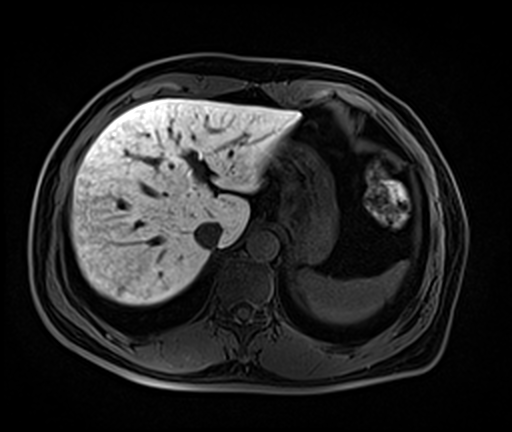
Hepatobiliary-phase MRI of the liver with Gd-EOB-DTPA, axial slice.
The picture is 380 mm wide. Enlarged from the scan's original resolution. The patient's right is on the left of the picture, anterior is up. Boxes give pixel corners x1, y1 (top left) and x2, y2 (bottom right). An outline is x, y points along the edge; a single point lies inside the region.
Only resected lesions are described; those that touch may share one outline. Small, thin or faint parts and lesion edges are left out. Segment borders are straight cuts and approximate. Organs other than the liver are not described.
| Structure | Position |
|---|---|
| S1 | outline 224,192 237,194 245,198 249,204 249,217 239,237 233,243 220,247 218,245 218,240 222,235 220,224 215,221 206,221 204,216 206,215 208,202 214,196 |
| S3 | outline 170,100 207,100 236,106 261,106 297,112 299,117 277,138 261,168 259,185 253,191 230,191 214,181 216,172 194,149 |
| S4 | outline 156,100 169,100 195,150 188,151 183,159 187,162 193,179 205,184 213,194 207,202 205,215 90,151 98,136 116,118 132,108 |
| S7 | outline 184,234 193,234 193,239 207,250 209,255 197,275 185,287 161,301 124,303 108,297 88,281 78,261 78,254 84,252 107,250 |
| S8 | outline 88,150 195,210 205,221 202,221 193,233 76,253 72,239 74,182 |